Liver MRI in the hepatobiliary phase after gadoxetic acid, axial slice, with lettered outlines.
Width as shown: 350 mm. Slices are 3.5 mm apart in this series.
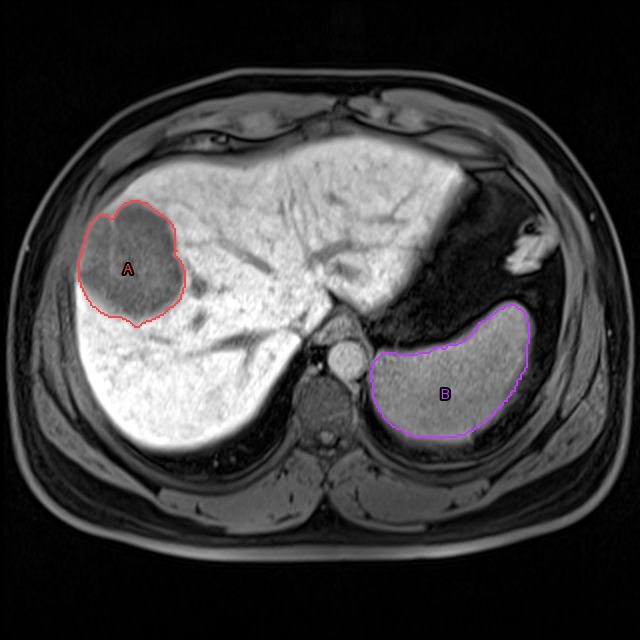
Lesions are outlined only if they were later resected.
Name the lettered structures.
A: liver lesion (later resected)
B: spleen